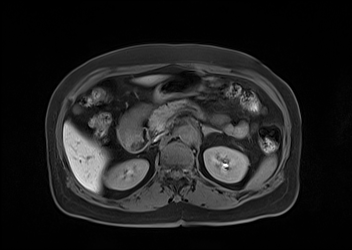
Liver MRI in the hepatobiliary phase after gadoxetic acid, axial image.
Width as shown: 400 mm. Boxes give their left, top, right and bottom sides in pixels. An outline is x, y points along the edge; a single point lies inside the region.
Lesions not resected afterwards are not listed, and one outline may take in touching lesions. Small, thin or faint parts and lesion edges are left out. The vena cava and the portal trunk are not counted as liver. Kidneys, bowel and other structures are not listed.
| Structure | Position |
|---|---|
| liver | outline (65, 123) (72, 126) (82, 137) (95, 146) (105, 157) (105, 162) (99, 177) (99, 188) (96, 191) (85, 187) (77, 179) (71, 168) (63, 141) (63, 128) and outline (152, 75) (161, 75) (164, 77) (158, 81) (149, 84) (141, 83) (136, 81) (136, 79) (138, 78) (141, 78) (145, 76) (151, 76) |
| spleen | outline (268, 158) (274, 158) (276, 160) (275, 167) (273, 171) (265, 180) (262, 181) (258, 185) (248, 188) (247, 187) (248, 182) (256, 175) (257, 170) (259, 169) (260, 165) (263, 163) (263, 161) |
| right paraspinal muscle group (erector spinae) | outline (155, 184) (160, 185) (163, 193) (166, 189) (171, 190) (172, 194) (168, 199) (168, 203) (147, 209) (131, 209) (120, 204) (125, 200) (137, 199) (139, 194) (147, 192) |
| left paraspinal muscle group (erector spinae) | outline (198, 182) (204, 184) (208, 188) (211, 188) (215, 192) (218, 190) (231, 193) (235, 196) (235, 201) (226, 207) (206, 207) (204, 203) (197, 205) (187, 200) (181, 193) (182, 188) (187, 186) (189, 191) (193, 193) |
No resected lesion lies on this slice.